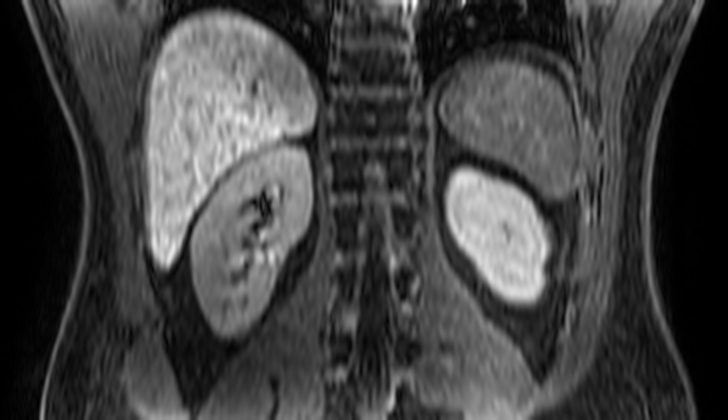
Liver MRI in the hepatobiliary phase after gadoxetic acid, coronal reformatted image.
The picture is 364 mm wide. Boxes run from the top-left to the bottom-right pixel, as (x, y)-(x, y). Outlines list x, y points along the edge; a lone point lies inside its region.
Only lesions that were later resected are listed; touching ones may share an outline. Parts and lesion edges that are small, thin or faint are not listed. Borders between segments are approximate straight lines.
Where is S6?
Outline (150, 124) (309, 126) (300, 135) (275, 139) (256, 151) (247, 151) (231, 163) (211, 185) (185, 225) (177, 254) (170, 263) (161, 263) (152, 250) (150, 234).
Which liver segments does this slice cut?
S6 and S7.
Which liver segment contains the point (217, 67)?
S7.